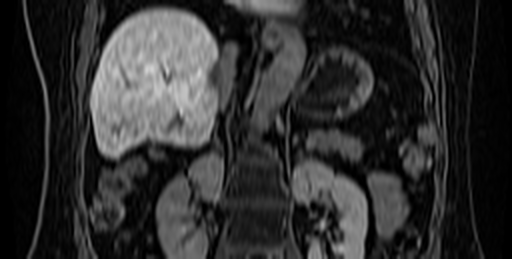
Gd-EOB-DTPA MRI, hepatobiliary phase, before liver resection, coronal reformat.
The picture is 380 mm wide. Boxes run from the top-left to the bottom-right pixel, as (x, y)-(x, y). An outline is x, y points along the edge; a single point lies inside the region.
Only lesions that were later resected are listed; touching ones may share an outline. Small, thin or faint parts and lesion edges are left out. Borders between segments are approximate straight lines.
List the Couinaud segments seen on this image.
S5 and S8.
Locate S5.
Outline (92, 89) (215, 89) (213, 104) (209, 110) (213, 118) (209, 136) (198, 145) (171, 145) (169, 141) (151, 141) (146, 137) (138, 145) (130, 145) (128, 149) (124, 149) (118, 157) (109, 157) (98, 148) (90, 108).
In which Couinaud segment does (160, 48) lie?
S8.
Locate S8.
Outline (145, 8) (180, 8) (183, 12) (190, 12) (192, 16) (196, 16) (205, 25) (213, 49) (215, 88) (92, 88) (102, 53) (112, 33) (129, 16) (135, 16).